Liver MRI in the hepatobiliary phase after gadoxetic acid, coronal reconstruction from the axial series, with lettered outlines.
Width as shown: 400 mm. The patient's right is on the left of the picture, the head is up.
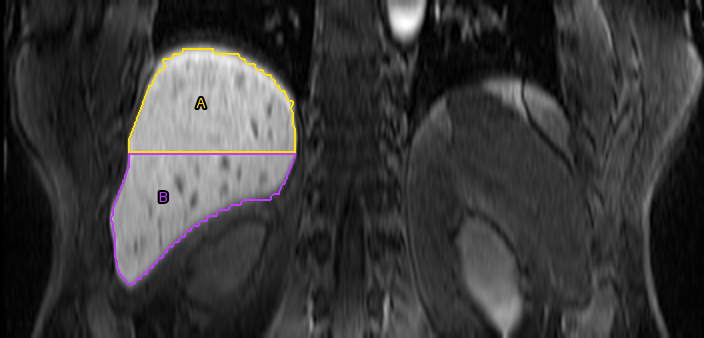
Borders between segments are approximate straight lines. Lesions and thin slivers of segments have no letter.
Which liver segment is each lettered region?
A: segment VII (right posterior section, superior)
B: segment VI (right posterior section, inferior)